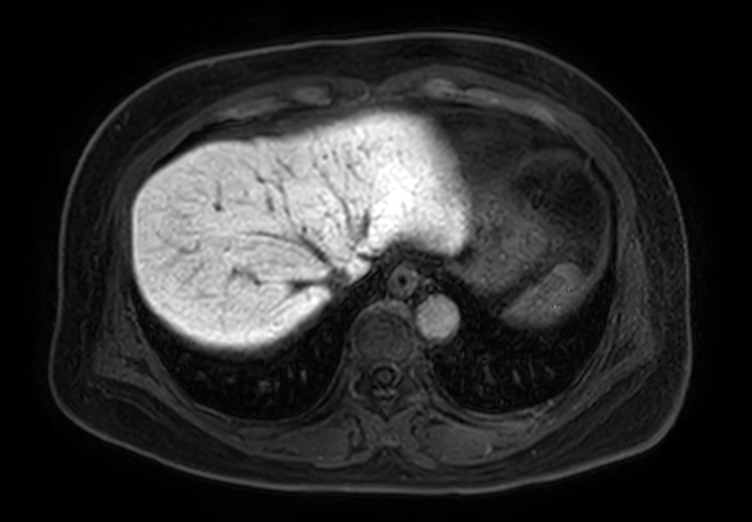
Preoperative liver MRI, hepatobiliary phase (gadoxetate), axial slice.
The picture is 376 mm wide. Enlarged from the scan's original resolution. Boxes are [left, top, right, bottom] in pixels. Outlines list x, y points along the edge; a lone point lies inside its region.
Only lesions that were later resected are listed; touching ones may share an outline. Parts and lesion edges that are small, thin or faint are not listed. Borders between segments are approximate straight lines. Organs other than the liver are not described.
{"Couinaud segment I": "outline 350,252 361,254 367,260 367,271 357,279 352,279 346,273 346,270 338,263", "Couinaud segment II": "outline 380,112 421,120 447,150 463,206 465,233 457,247 440,249 415,237 394,237 369,253 354,251 334,124", "Couinaud segment IV": "outline 332,124 353,251 328,265 208,144 285,138", "Couinaud segment VII": "outline 138,278 317,282 327,295 293,327 269,341 257,345 216,345 186,335 156,313", "Couinaud segment VIII": "outline 206,144 329,266 321,279 138,277 132,249 132,212 140,190 156,172"}
No lesion that was later resected is cut by this slice.